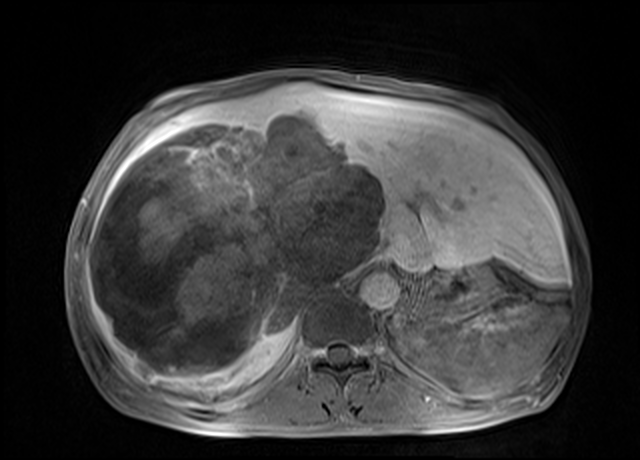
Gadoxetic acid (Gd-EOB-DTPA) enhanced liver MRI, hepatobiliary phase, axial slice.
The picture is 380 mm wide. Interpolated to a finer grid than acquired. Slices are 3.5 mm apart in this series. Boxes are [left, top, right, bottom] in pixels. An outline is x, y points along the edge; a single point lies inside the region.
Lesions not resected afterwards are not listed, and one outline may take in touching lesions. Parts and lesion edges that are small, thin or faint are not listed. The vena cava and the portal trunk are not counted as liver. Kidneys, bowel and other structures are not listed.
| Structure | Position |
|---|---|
| liver | [84, 82, 571, 387] |
| spleen | [400, 302, 569, 397] |
| lesion | [88, 110, 387, 381]; 187 mm across on this slice; darker than the surrounding parenchyma |